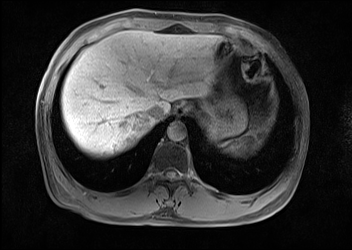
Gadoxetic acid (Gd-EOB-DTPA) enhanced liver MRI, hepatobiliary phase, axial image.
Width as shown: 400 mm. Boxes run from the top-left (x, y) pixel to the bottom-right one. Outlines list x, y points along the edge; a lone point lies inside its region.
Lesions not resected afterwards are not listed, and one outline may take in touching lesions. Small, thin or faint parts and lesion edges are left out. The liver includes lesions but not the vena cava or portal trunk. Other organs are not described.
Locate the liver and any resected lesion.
The liver lies at outline 128,30 175,35 220,35 223,39 212,51 214,76 205,96 182,97 170,101 167,113 157,105 151,106 144,113 149,115 153,122 133,146 99,156 82,149 71,135 63,114 63,88 72,65 88,48 111,35. The hepatic lesion occupies outline 143,114 147,114 150,116 150,127 147,132 146,132 133,146 130,147 127,145 126,140 134,130 133,126 137,119, longest diameter 43 mm here.